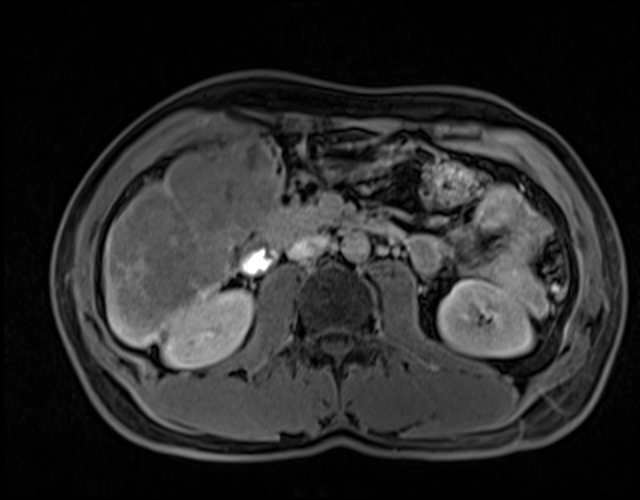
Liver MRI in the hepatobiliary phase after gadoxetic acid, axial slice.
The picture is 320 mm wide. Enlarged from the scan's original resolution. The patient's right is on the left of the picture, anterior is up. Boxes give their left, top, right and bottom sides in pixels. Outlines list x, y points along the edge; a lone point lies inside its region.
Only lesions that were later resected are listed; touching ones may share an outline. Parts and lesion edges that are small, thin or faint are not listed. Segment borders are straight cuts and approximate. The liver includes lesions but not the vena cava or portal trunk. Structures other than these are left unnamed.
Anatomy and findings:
- Liver: outline (214, 124) (253, 126) (277, 146) (285, 168) (285, 191) (279, 196) (283, 209) (261, 231) (233, 248) (227, 279) (211, 297) (188, 309) (149, 343) (134, 347) (112, 331) (106, 313) (104, 258) (108, 232) (140, 192) (163, 182) (180, 158) (200, 151) (202, 136)
- Right paraspinal muscle group: outline (280, 366) (292, 378) (300, 366) (310, 374) (329, 374) (333, 407) (317, 420) (315, 435) (210, 431) (170, 417) (152, 397) (152, 390) (172, 376) (196, 380) (231, 376) (265, 386)
- Left paraspinal muscle group: outline (394, 362) (406, 372) (455, 372) (499, 380) (511, 392) (511, 411) (497, 425) (423, 437) (402, 437) (409, 425) (387, 431) (371, 425) (366, 429) (350, 409) (346, 382) (356, 370) (371, 374) (376, 368) (387, 380)
- Lesion: outline (214, 124) (253, 126) (277, 146) (285, 168) (285, 191) (279, 196) (283, 209) (233, 248) (227, 279) (211, 297) (136, 343) (122, 335) (110, 283) (112, 232) (140, 192) (163, 184) (180, 158) (200, 151) (202, 136); lying in S5, partly also S6; longest diameter 124 mm here; hypointense relative to the liver